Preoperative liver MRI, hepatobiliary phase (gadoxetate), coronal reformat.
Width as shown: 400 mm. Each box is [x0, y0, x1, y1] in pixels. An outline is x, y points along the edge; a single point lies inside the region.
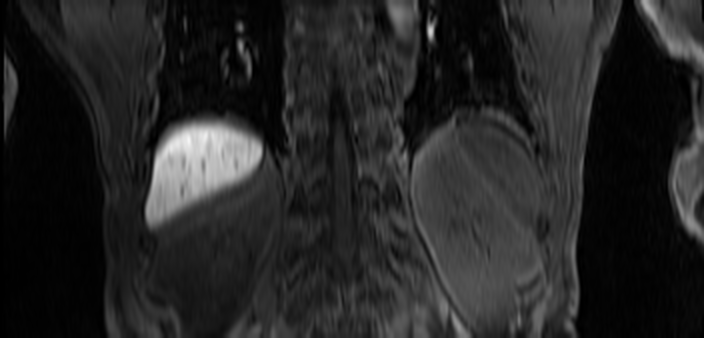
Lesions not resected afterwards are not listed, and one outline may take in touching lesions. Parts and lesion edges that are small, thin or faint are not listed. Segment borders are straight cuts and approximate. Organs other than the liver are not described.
{"segment VI": "(166, 197)", "segment VII": "(206, 150)"}
No resected lesion lies on this slice.